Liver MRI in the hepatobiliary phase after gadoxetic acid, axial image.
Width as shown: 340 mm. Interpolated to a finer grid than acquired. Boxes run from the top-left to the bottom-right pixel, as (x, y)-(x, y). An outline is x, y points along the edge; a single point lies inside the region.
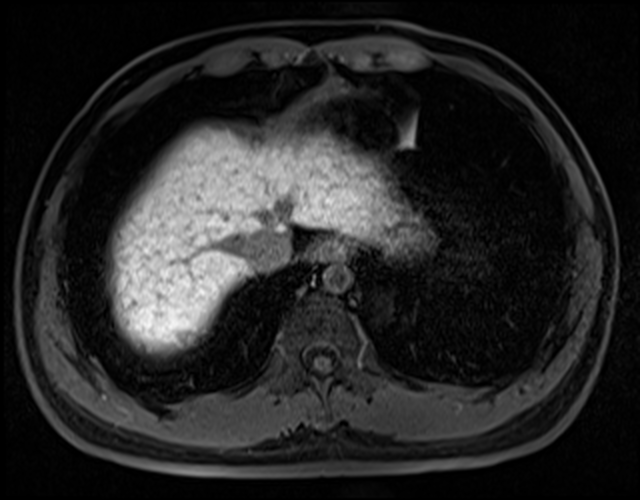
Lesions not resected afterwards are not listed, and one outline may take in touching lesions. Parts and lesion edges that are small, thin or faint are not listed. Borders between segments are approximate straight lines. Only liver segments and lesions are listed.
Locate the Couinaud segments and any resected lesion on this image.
Segment II (left lateral section, superior): (296, 136)-(423, 251). Segment IV (left medial section) lies at outline (206, 126) (229, 130) (238, 138) (258, 144) (282, 138) (297, 142) (295, 221) (268, 223) (182, 141) (188, 132). Segment VII (right posterior section, superior) occupies (112, 246)-(247, 349). Segment VIII (right anterior section, superior) occupies outline (180, 140) (261, 216) (265, 225) (248, 233) (239, 245) (114, 247) (114, 236) (124, 214) (164, 154). The lesion is seen at (386, 214)-(423, 251), located in segment II, 22 mm across on this slice, hypointense relative to the liver.